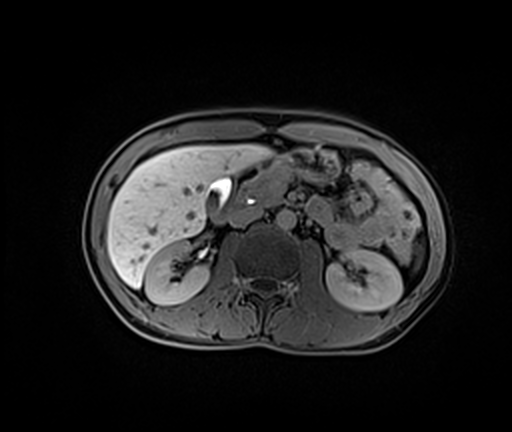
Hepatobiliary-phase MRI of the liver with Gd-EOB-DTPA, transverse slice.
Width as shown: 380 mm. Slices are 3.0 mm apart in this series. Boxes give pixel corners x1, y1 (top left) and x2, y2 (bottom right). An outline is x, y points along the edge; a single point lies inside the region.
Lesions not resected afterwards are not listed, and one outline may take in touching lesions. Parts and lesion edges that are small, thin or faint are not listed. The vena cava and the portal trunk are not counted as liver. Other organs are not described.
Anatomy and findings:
- Liver: outline 242,144 265,148 267,153 237,171 228,171 212,177 207,184 203,227 193,235 176,239 158,249 147,262 139,287 132,287 126,283 114,267 108,251 108,226 112,204 130,174 140,164 170,150
- Right paraspinal musculature: x1=160 y1=296 x2=257 y2=341
- Left paraspinal musculature: x1=270 y1=306 x2=379 y2=345
No resected lesion lies on this slice.